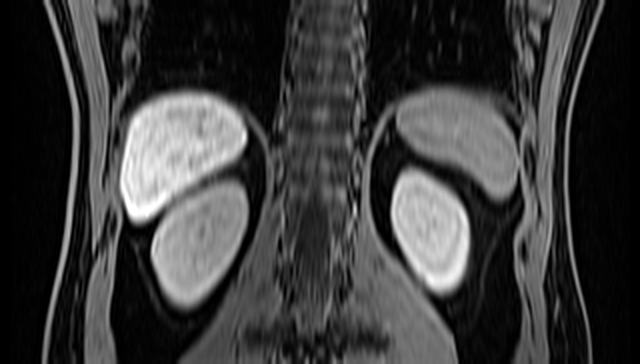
Liver MRI in the hepatobiliary phase after gadoxetic acid, coronal reformat.
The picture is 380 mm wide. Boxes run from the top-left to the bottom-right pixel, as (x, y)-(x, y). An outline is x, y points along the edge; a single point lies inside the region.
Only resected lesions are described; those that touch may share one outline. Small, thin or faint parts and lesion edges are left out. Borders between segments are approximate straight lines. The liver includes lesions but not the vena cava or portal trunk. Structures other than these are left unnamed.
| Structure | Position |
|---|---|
| liver | (120, 91)-(245, 221) |
| spleen | (398, 86)-(519, 201) |
This slice passes through no resected lesion.